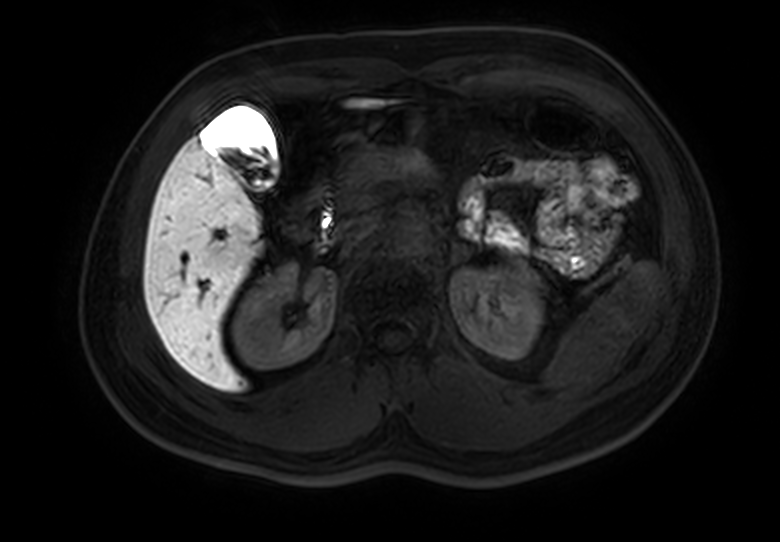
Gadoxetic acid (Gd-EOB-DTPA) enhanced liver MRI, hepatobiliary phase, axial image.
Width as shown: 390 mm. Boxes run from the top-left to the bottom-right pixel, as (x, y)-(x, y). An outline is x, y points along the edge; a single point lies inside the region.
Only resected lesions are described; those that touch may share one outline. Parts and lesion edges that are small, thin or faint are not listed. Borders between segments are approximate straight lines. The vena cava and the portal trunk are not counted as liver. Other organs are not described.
The liver is seen at outline (186, 138) (199, 144) (201, 151) (231, 176) (251, 204) (257, 222) (257, 247) (251, 256) (255, 263) (233, 292) (217, 326) (219, 353) (243, 380) (241, 393) (214, 391) (172, 361) (152, 327) (142, 293) (142, 250) (152, 192) (172, 154). Spleen: outline (636, 262) (649, 262) (659, 278) (657, 305) (645, 327) (603, 369) (580, 377) (579, 381) (564, 383) (563, 387) (550, 387) (544, 370) (550, 365) (558, 342) (576, 322) (597, 310) (598, 304) (616, 291) (618, 282). The right back muscle group (paraspinal) is seen at outline (348, 358) (391, 370) (391, 401) (381, 402) (381, 413) (365, 435) (323, 449) (268, 449) (242, 435) (242, 426) (252, 414) (302, 380). The left back muscle group (paraspinal) occupies outline (434, 358) (469, 368) (522, 398) (543, 402) (553, 409) (541, 429) (517, 449) (450, 449) (430, 441) (412, 423) (416, 408) (406, 397) (406, 384) (412, 370) (423, 368).
No lesion that was later resected is cut by this slice.